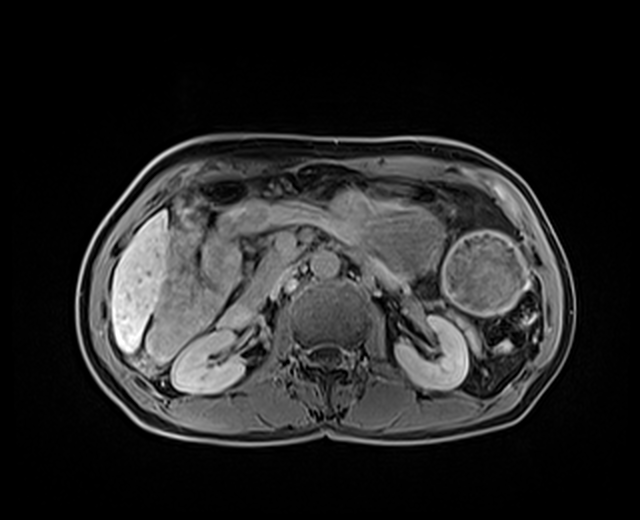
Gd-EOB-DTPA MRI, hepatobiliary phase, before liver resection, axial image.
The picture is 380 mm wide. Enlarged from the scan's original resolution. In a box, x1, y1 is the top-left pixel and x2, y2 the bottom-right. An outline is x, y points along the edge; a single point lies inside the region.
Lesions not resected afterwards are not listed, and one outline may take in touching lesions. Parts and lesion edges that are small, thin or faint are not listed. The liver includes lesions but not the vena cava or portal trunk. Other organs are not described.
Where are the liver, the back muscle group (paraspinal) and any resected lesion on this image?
The liver occupies outline 162,208 167,210 165,271 157,288 153,311 145,322 141,343 135,353 128,355 118,349 112,327 114,270 138,230. The right back muscle group (paraspinal) occupies outline 270,382 283,382 288,388 296,382 309,382 319,388 321,405 309,414 313,418 309,427 192,429 170,413 172,400 197,398 223,402. The left back muscle group (paraspinal) is seen at outline 372,374 379,374 392,384 413,392 418,404 424,400 463,398 475,404 475,413 443,425 399,431 344,423 344,412 334,405 336,386 363,388.
No resected lesion lies on this slice.